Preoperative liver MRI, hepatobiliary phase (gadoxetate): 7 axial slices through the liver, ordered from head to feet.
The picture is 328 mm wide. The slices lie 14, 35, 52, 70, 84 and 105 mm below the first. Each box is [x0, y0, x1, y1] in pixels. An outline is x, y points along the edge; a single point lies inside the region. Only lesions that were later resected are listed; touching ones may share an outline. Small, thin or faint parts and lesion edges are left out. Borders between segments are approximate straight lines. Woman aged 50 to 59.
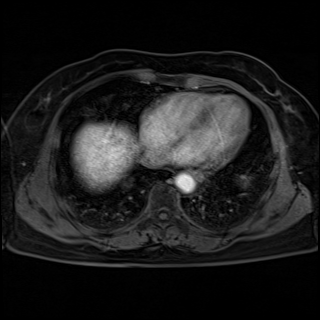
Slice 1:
Shows segments IV, VII and VIII.
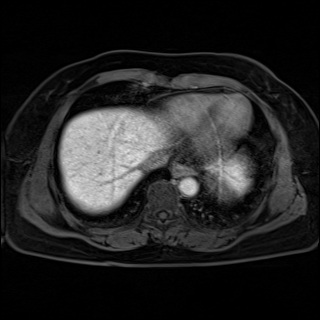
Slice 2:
Shows segments II, IV, VII and VIII.
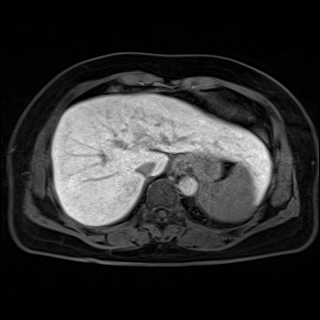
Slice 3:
Shows segments I, II, IV, VII and VIII.
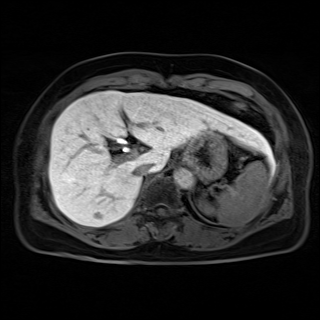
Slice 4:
Shows segments I, III, IV, V and VI. Liver lesion at [92, 211, 102, 221], located in segment VI, 12 mm across on this slice, hypointense to the surrounding liver.
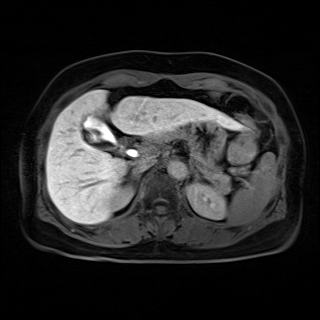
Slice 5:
Shows segments III, IV, V and VI.
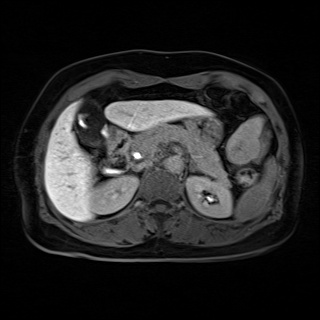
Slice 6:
Shows segments III, IV, V and VI.
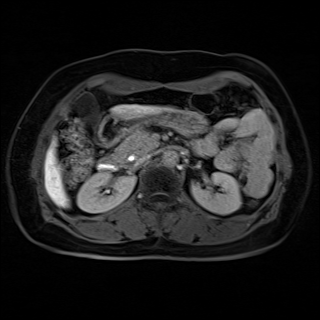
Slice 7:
Shows the liver.
Impression: liver lesion in segment VI, up to 12 mm across; later resected. Pathology after resection: hepatocellular carcinoma. Non-tumoral liver on pathology: fibrosis or cirrhosis.